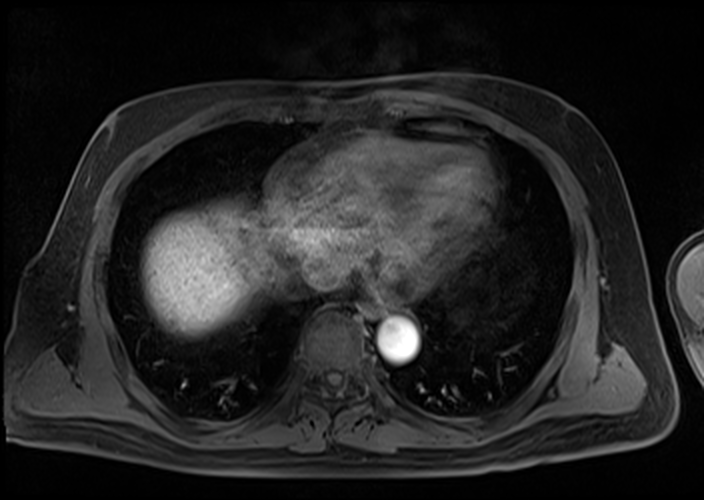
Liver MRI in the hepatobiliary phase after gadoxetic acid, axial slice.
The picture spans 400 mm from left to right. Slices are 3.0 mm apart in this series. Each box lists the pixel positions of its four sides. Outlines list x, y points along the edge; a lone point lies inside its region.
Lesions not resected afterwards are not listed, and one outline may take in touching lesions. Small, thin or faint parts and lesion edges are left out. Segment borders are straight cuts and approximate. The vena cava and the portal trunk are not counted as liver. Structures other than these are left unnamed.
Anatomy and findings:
- Liver: outline (212, 214) (227, 214) (242, 222) (253, 222) (261, 230) (263, 239) (271, 244) (273, 259) (277, 260) (279, 268) (279, 281) (268, 287) (231, 323) (199, 335) (176, 335) (162, 329) (148, 307) (142, 285) (142, 262) (154, 230) (174, 220)
No lesion that was later resected is cut by this slice.